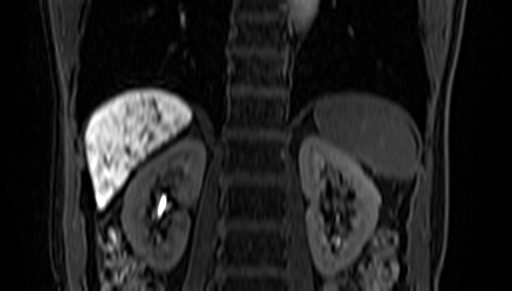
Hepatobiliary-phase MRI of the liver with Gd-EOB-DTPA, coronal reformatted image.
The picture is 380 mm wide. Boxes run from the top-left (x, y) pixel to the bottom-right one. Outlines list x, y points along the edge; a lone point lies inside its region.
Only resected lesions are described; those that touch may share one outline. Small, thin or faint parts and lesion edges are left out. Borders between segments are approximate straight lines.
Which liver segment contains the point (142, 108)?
Segment VII.
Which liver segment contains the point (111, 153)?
Segment VI.
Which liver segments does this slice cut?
Segments VI and VII.